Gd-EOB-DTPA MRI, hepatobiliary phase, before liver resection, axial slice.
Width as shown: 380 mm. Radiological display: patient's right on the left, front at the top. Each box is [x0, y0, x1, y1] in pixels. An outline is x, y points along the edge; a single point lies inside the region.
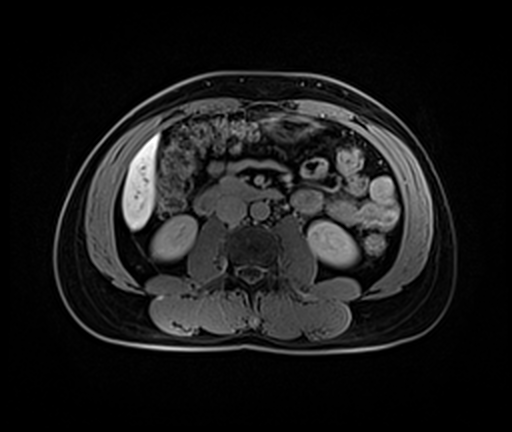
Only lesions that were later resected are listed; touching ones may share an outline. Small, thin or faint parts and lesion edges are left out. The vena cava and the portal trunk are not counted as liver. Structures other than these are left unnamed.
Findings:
- Liver: [122, 138, 157, 229]
- Right paraspinal muscle group (erector spinae): [150, 292, 249, 335]
- Left paraspinal muscle group (erector spinae): [260, 296, 351, 337]
This slice passes through no resected lesion.